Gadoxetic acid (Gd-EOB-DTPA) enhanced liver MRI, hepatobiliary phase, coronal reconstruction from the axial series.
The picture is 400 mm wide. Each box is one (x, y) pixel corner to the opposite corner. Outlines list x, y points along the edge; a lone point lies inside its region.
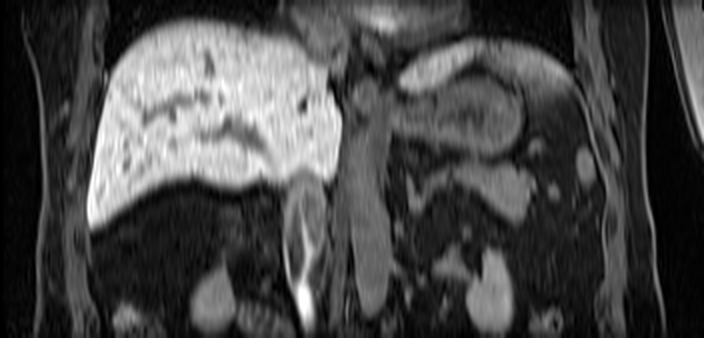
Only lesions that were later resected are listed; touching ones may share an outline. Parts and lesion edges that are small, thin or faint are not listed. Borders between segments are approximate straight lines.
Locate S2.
Outline 465,37 484,37 485,46 468,62 461,62 456,73 439,78 436,89 419,94 416,89 405,89 400,83 411,63 426,58 429,53 446,53.
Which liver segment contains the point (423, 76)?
S2.
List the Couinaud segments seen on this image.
S1, S2, S5 and S8.
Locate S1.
Outline 320,69 329,75 327,93 341,112 341,141 333,178 330,184 323,184 310,168 299,168 292,179 283,179 274,167 272,138 278,122 292,109 292,101 304,93.